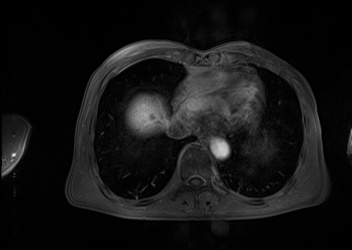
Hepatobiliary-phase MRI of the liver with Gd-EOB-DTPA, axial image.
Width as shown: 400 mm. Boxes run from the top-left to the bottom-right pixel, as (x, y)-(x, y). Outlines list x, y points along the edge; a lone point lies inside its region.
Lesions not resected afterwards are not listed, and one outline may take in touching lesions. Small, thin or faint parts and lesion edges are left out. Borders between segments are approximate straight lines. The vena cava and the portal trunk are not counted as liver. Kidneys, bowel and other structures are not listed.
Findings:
- Liver: outline (146, 96) (156, 97) (160, 100) (166, 123) (164, 126) (153, 132) (142, 134) (134, 130) (130, 125) (128, 111) (139, 98)